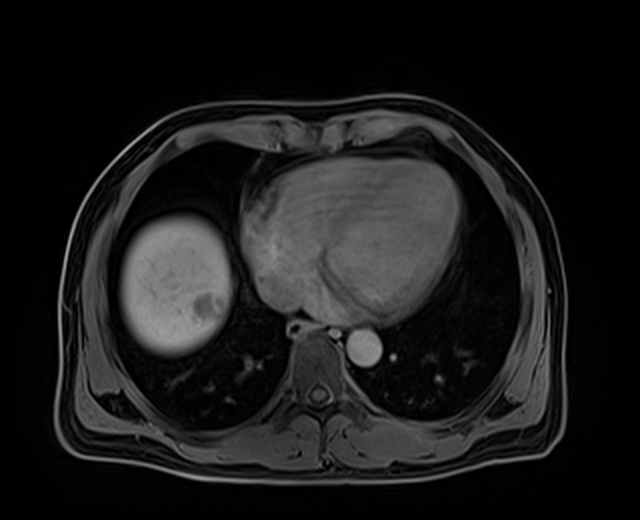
Liver MRI in the hepatobiliary phase after gadoxetic acid, transverse slice.
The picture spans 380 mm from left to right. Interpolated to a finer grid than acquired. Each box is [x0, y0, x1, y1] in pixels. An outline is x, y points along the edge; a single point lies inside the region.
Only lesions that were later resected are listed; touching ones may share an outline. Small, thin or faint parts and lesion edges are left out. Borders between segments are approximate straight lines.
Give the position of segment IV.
Outline 176,216 197,216 209,224 225,254 227,277 162,223.
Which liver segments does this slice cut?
Segments IV, VII and VIII.
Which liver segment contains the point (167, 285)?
Segment VIII.
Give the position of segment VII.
Outline 218,322 223,323 205,341 184,347 183,349 174,349 173,351 164,351 163,349 150,347 132,335 132,332 139,332 140,330 199,326 200,324 217,324.
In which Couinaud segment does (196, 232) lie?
Segment IV.
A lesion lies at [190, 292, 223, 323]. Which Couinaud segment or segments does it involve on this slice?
Segment VIII.
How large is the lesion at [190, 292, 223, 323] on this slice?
About 22 mm.